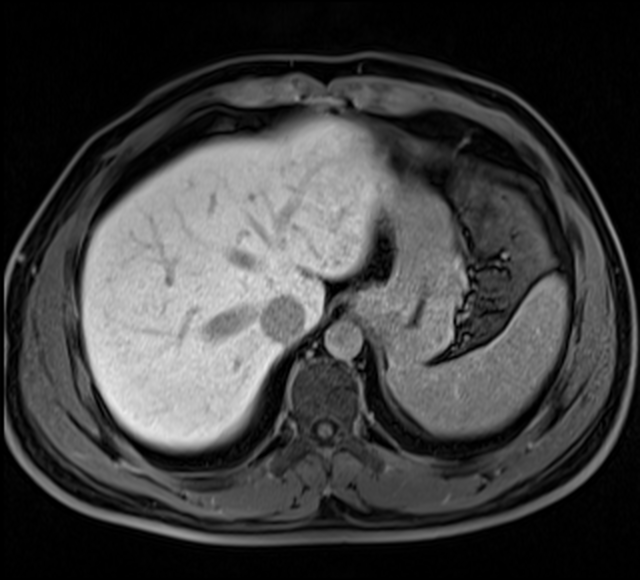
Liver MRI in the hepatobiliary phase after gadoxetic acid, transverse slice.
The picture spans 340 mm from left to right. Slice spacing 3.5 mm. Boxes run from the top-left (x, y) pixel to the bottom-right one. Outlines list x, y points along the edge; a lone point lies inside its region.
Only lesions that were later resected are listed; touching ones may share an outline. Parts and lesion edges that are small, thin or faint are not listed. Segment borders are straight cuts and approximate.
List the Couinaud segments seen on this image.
Couinaud segments I, II, IV, VII and VIII.
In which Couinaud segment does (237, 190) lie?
Couinaud segment IV.
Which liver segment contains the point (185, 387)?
Couinaud segment VII.
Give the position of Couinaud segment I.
Outline 290,270 301,270 319,278 323,284 323,309 309,329 304,329 302,306 293,297 278,293 280,278.